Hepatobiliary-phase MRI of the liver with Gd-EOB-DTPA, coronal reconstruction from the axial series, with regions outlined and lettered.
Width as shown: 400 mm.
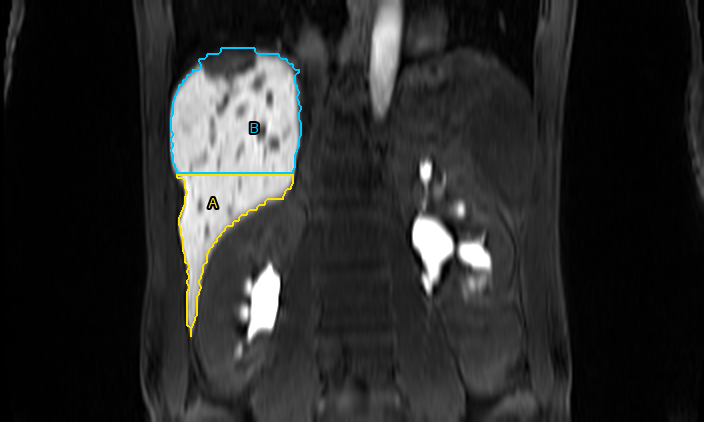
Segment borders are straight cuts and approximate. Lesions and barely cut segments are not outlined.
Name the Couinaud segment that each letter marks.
A: segment VI (right posterior section, inferior)
B: segment VII (right posterior section, superior)